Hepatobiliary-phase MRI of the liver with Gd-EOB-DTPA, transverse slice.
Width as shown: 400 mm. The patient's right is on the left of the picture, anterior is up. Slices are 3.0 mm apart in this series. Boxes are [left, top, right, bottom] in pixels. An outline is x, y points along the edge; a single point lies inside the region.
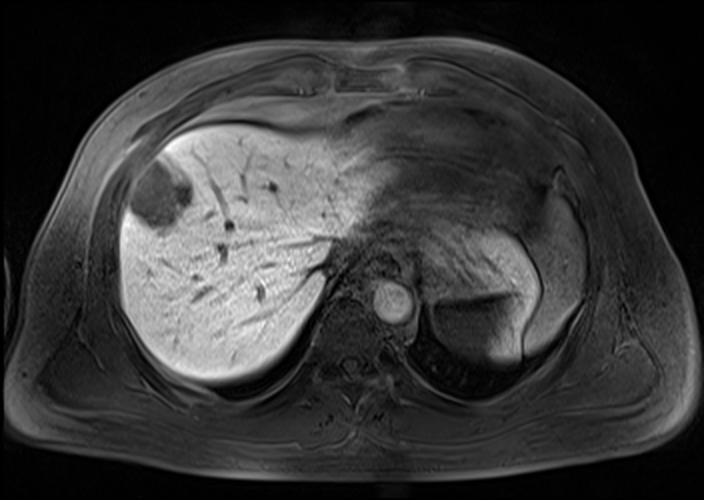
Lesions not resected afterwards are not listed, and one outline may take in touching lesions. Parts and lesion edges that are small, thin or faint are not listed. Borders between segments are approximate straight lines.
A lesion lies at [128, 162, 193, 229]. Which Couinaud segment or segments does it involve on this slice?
Couinaud segment VIII.
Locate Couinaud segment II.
Outline 332,156 339,156 350,164 367,164 381,168 391,174 391,179 355,231 339,241 332,239 330,243 and outline 454,226 488,234 492,230 503,230 511,236 537,274 535,293 524,297 507,285 486,283 469,267 436,263 428,248.
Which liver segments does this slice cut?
Couinaud segments II, IV, VII and VIII.
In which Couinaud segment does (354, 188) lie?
Couinaud segment II.
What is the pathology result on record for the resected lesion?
Hepatocellular carcinoma.